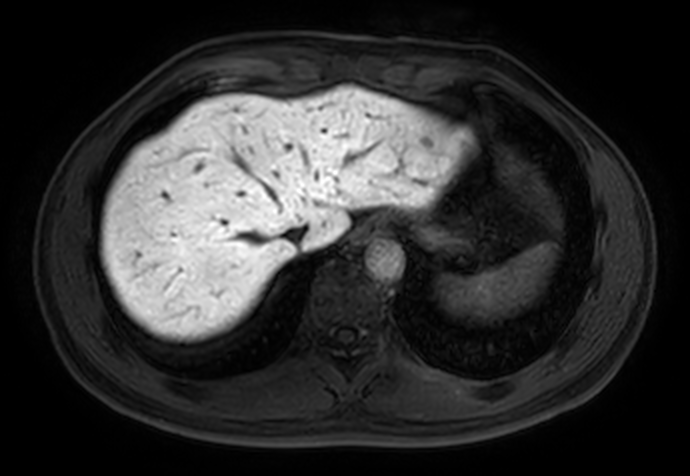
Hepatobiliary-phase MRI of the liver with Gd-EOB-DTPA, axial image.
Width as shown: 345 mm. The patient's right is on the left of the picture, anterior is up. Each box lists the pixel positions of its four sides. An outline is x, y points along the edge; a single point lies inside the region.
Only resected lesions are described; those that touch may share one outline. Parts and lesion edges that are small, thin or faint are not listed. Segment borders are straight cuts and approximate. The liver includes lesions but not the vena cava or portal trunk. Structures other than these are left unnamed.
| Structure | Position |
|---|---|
| liver | outline (342, 86) (393, 98) (469, 132) (469, 151) (435, 197) (423, 207) (384, 203) (350, 209) (349, 227) (313, 249) (302, 245) (305, 225) (298, 221) (288, 227) (279, 235) (293, 246) (293, 253) (269, 274) (249, 307) (223, 329) (199, 337) (170, 337) (136, 319) (104, 261) (106, 202) (130, 154) (210, 98) (253, 94) (287, 102) (323, 96) |
| spleen | outline (534, 244) (553, 244) (555, 261) (537, 295) (519, 307) (491, 315) (466, 315) (454, 309) (440, 293) (440, 282) (446, 276) (473, 280) (505, 264) (512, 256) (523, 254) |